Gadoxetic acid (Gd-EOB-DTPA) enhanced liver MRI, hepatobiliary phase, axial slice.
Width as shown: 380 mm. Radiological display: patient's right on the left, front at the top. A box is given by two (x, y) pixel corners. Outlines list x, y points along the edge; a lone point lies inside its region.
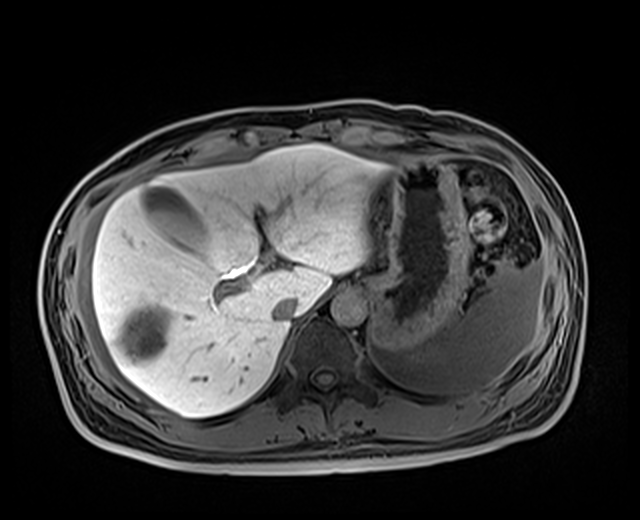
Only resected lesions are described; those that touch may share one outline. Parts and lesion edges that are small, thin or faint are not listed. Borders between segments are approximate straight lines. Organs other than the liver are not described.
{"segment I": "outline (298, 264) (329, 274) (331, 283) (309, 309) (296, 315) (293, 299) (274, 301) (258, 280) (270, 272)", "segment III": "(254, 144)-(383, 275)", "segment IV": "(166, 162)-(265, 265)", "segment VII": "(102, 316)-(287, 415)", "segment VIII": "outline (124, 196) (141, 208) (155, 233) (170, 246) (190, 254) (205, 248) (227, 264) (219, 283) (230, 298) (247, 292) (256, 282) (263, 284) (277, 302) (271, 313) (100, 327) (92, 289) (94, 254) (110, 208)", "lesion": "(112, 300)-(177, 367); in segment VII with extension into segment VIII; longest diameter 47 mm here; hypointense relative to the liver"}